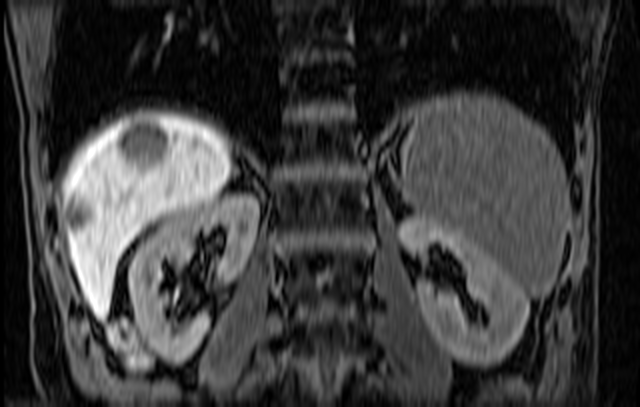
Gadoxetic acid (Gd-EOB-DTPA) enhanced liver MRI, hepatobiliary phase, coronal reformatted image.
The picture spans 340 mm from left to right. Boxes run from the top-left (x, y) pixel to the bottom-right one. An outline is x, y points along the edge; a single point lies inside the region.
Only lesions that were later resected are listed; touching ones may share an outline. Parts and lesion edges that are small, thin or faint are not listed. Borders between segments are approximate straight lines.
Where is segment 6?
Outline 69,169 227,170 227,179 211,202 195,202 192,208 161,214 135,233 121,250 113,272 107,320 97,321 60,213.
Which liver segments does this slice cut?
Segments 6 and 7.
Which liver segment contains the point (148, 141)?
Segment 7.
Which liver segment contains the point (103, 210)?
Segment 6.
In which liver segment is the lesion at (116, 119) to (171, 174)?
Segment 7.
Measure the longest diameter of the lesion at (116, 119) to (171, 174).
About 32 mm.
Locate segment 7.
Outline 133,113 178,113 181,119 208,124 221,137 229,168 70,168 71,164 80,162 78,154 93,136 100,136 121,119 130,119.
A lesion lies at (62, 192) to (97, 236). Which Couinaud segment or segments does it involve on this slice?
Segment 6.